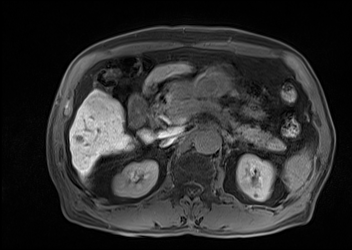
Liver MRI in the hepatobiliary phase after gadoxetic acid, transverse slice.
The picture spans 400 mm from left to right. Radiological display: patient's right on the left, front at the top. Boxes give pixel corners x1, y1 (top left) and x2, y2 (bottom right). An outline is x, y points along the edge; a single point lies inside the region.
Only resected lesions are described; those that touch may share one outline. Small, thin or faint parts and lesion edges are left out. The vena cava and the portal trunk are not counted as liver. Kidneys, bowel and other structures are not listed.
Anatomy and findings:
- Liver: box x1=70 y1=91 x2=134 y2=177 and box x1=137 y1=129 x2=155 y2=144 and outline 171,64 188,64 190,65 191,69 188,72 173,73 162,79 157,80 156,91 148,95 144,94 143,87 145,84 145,80 149,76 151,72 158,67 and box x1=158 y1=126 x2=183 y2=137
- Spleen: x1=286 y1=149 x2=308 y2=188
- Right back muscle group (paraspinal): x1=109 y1=199 x2=186 y2=226
- Left back muscle group (paraspinal): x1=193 y1=203 x2=272 y2=228
No resected lesion lies on this slice.